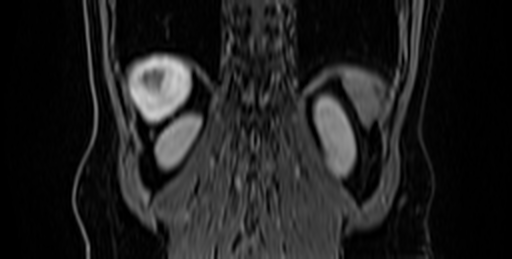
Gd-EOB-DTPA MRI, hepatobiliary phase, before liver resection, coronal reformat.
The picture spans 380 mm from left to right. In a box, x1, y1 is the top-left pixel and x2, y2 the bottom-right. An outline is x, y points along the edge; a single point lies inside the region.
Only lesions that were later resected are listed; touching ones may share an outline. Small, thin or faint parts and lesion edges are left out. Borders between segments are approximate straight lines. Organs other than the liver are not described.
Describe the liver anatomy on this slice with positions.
Segment VI: x1=130 y1=73 x2=189 y2=120. Segment VII occupies x1=134 y1=57 x2=187 y2=72. Focal liver lesion: x1=142 y1=69 x2=165 y2=88, in segment VI, longest diameter 19 mm here, darker than the surrounding parenchyma.